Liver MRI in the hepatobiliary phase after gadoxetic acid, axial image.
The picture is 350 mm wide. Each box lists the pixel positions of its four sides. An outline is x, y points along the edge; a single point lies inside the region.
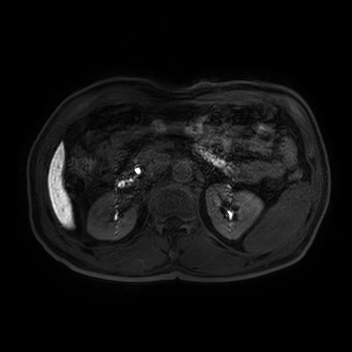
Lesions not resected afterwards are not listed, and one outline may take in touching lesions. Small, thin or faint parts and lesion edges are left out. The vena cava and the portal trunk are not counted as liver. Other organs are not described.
Liver: outline (61, 144) (62, 145) (63, 154) (60, 169) (60, 181) (61, 187) (70, 206) (72, 219) (71, 226) (63, 224) (58, 218) (53, 207) (49, 189) (48, 179) (51, 163). Spleen: outline (296, 185) (306, 187) (306, 206) (297, 227) (283, 242) (278, 243) (277, 245) (263, 249) (262, 251) (247, 250) (245, 248) (245, 241) (248, 235) (259, 225) (266, 212) (273, 209) (281, 201) (284, 193). Right paraspinal musculature: left=102, top=235, right=169, bottom=271. Left paraspinal musculature: left=178, top=234, right=246, bottom=270.
No lesion that was later resected is cut by this slice.